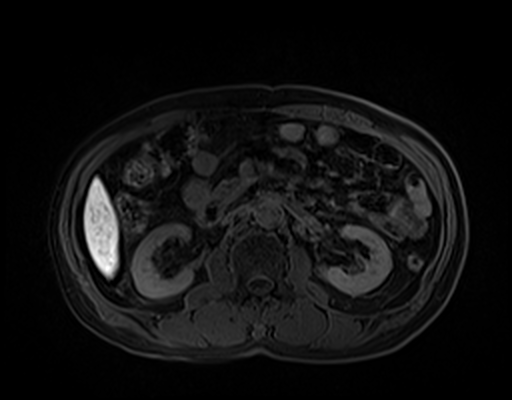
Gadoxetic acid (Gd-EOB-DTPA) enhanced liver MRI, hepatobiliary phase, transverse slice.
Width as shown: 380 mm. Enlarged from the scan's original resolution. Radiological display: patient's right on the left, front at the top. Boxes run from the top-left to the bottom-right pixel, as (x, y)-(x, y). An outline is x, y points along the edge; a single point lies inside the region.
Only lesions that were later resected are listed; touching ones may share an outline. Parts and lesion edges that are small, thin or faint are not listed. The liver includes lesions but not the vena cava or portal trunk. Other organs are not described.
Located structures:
- Liver: outline (94, 180) (99, 180) (113, 212) (113, 219) (119, 224) (119, 235) (113, 250) (115, 263) (111, 273) (106, 273) (96, 263) (94, 252) (86, 241) (88, 232) (84, 223) (84, 212) (88, 192)
- Right paraspinal muscle group (erector spinae): outline (210, 300) (225, 300) (236, 308) (245, 306) (253, 312) (253, 323) (245, 322) (247, 335) (239, 345) (184, 345) (174, 343) (162, 333) (160, 320) (164, 316) (187, 314) (189, 319) (193, 320) (198, 306)
- Left paraspinal muscle group (erector spinae): outline (294, 298) (311, 298) (324, 314) (331, 312) (357, 322) (359, 331) (347, 345) (341, 347) (280, 343) (274, 337) (276, 328) (268, 325) (266, 321) (266, 312) (280, 304) (291, 308)